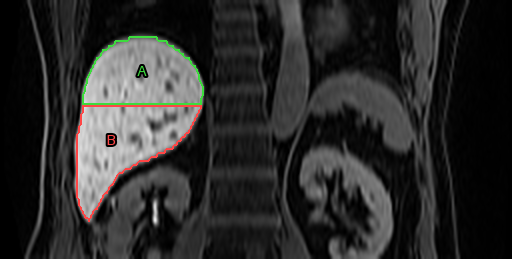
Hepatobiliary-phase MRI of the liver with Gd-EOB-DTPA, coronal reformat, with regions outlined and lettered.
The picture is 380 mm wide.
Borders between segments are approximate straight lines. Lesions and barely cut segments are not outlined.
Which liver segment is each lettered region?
A: Couinaud segment VII
B: Couinaud segment VI